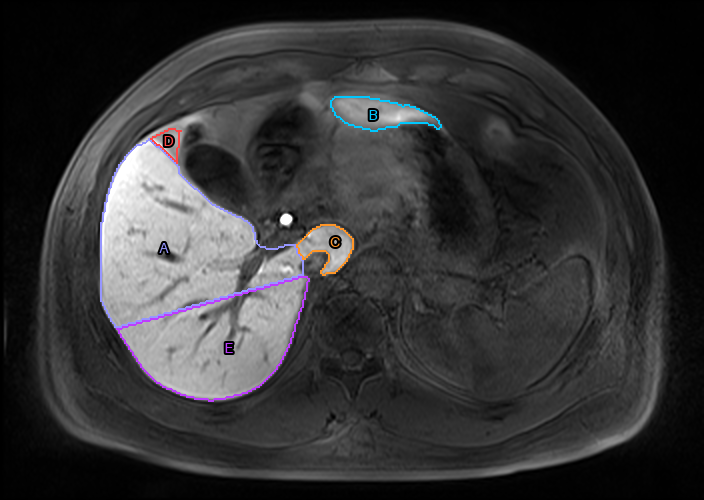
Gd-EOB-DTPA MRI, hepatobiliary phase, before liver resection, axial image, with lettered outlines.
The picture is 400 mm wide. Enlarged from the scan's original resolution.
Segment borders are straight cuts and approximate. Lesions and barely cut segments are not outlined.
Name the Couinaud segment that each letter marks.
A: segment V
B: segment III
C: segment I
D: segment IV
E: segment VI